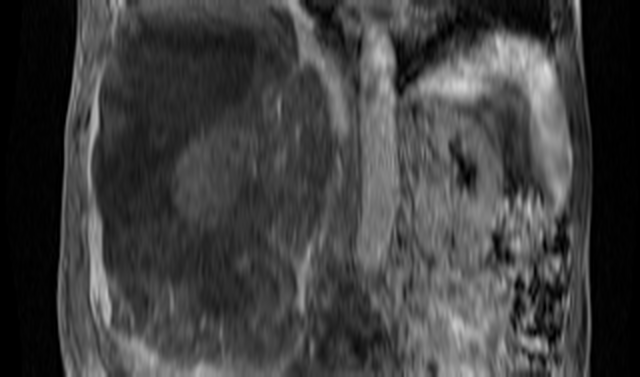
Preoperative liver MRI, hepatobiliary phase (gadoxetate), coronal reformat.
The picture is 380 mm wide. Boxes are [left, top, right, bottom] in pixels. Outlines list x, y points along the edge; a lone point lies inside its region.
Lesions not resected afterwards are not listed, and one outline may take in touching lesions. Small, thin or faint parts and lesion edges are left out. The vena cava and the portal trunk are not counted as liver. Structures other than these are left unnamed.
The liver occupies box [84, 0, 351, 376] and outline 495,41 543,42 545,57 555,66 553,75 559,78 557,86 563,95 572,152 565,152 562,146 543,146 534,139 528,122 534,95 518,81 493,81 478,93 425,93 418,86 418,78 429,65 460,59 463,53 492,47 and point (561, 187). Lesion: [90, 0, 341, 376], longest diameter 243 mm here, hypointense to the surrounding liver.